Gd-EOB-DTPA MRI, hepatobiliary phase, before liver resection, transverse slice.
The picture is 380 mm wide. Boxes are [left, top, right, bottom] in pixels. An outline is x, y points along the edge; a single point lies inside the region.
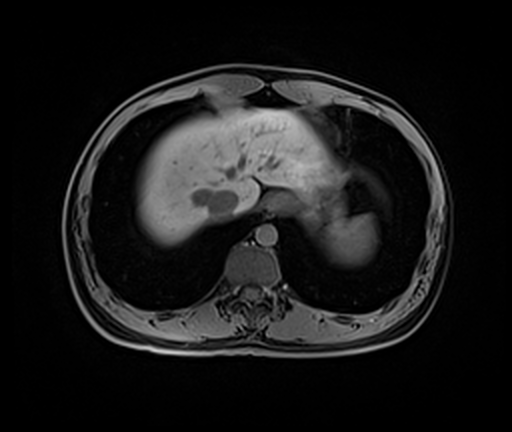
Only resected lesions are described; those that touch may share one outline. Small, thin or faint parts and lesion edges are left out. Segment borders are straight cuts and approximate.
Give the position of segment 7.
Outline 142,192 195,196 195,201 207,208 207,217 183,239 173,243 160,241 142,219.
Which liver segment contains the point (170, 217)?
Segment 7.
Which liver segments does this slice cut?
Segments 1, 2, 4, 7 and 8.